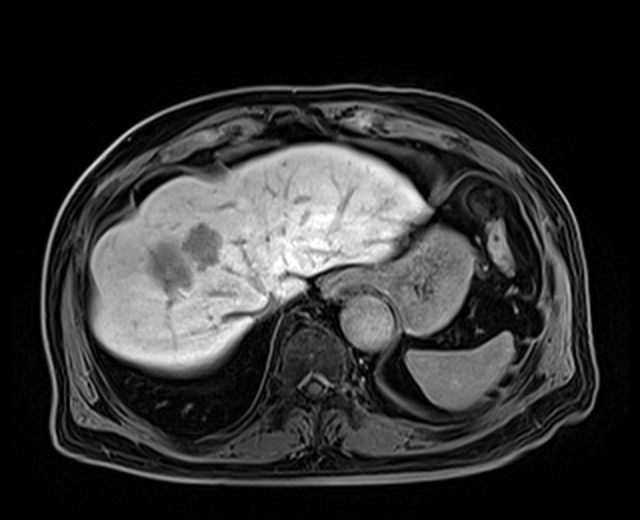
Hepatobiliary-phase MRI of the liver with Gd-EOB-DTPA, axial image.
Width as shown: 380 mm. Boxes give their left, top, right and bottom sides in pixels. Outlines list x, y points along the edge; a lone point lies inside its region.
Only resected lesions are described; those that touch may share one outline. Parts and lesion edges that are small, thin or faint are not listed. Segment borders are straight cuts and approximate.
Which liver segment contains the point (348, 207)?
Segment II.
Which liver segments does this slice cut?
Segments I, II, IV, VII and VIII.
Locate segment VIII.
Outline (158, 186) (248, 270) (269, 282) (269, 297) (261, 309) (217, 317) (96, 323) (90, 315) (90, 250) (98, 234) (133, 212).
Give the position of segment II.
Outline (306, 144) (345, 144) (391, 162) (429, 200) (431, 213) (379, 261) (340, 265) (318, 271) (311, 277) (296, 273) (288, 150) (292, 146).
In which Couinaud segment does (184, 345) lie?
Segment VII.
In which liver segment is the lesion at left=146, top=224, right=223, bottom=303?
Segment VIII.
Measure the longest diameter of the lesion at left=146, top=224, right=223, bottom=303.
About 51 mm.